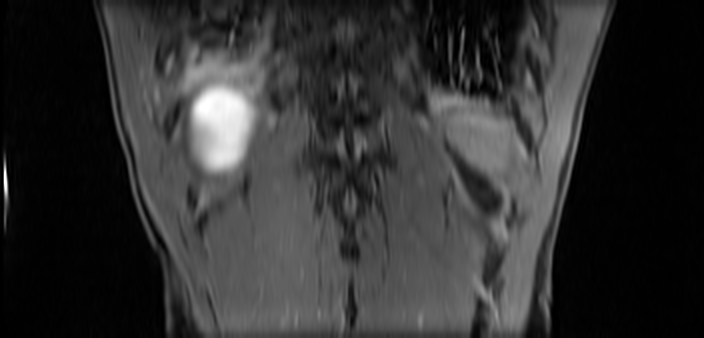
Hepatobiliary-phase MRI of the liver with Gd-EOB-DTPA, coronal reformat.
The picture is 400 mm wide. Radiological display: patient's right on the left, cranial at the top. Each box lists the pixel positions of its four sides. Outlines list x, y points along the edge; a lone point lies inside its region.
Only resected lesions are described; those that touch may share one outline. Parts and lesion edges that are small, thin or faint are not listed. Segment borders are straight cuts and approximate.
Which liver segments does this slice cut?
Segments VI and VII.
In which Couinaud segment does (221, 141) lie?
Segment VI.